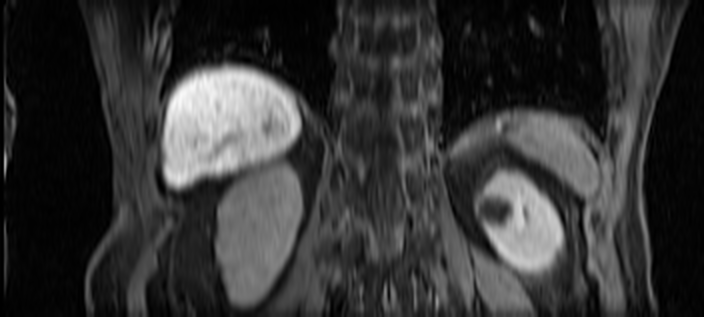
Hepatobiliary-phase MRI of the liver with Gd-EOB-DTPA, coronal reconstruction from the axial series.
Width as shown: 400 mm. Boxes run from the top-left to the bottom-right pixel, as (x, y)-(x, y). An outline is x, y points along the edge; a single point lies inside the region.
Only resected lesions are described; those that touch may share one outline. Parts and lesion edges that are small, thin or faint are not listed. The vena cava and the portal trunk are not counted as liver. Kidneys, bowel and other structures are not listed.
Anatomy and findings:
- Liver: outline (203, 69) (254, 69) (257, 74) (266, 74) (275, 85) (281, 85) (293, 96) (299, 125) (285, 151) (279, 152) (277, 157) (267, 157) (264, 163) (245, 163) (230, 173) (203, 173) (200, 179) (193, 179) (190, 184) (169, 184) (164, 172) (168, 107) (182, 80) (191, 74) (200, 74)
- Spleen: outline (523, 116) (556, 116) (559, 122) (565, 122) (571, 128) (589, 154) (591, 172) (595, 175) (590, 189) (575, 189) (544, 163) (539, 163) (536, 157) (526, 157) (520, 147) (514, 146) (508, 133)
No resected lesion lies on this slice.